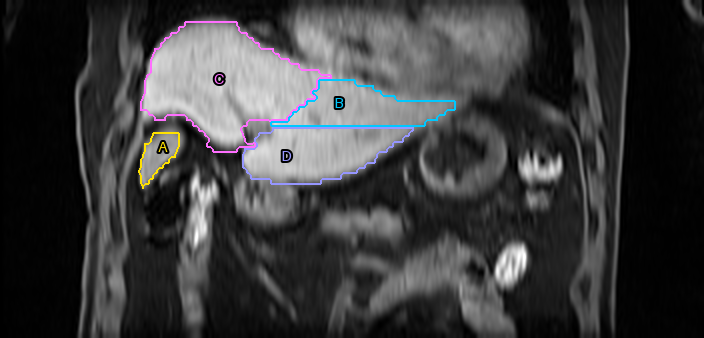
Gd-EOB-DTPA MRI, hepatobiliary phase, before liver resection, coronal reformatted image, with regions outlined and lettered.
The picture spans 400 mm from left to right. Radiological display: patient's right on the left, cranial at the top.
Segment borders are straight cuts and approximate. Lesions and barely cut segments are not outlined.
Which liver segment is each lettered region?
A: segment V
B: segment II
C: segment IV
D: segment III